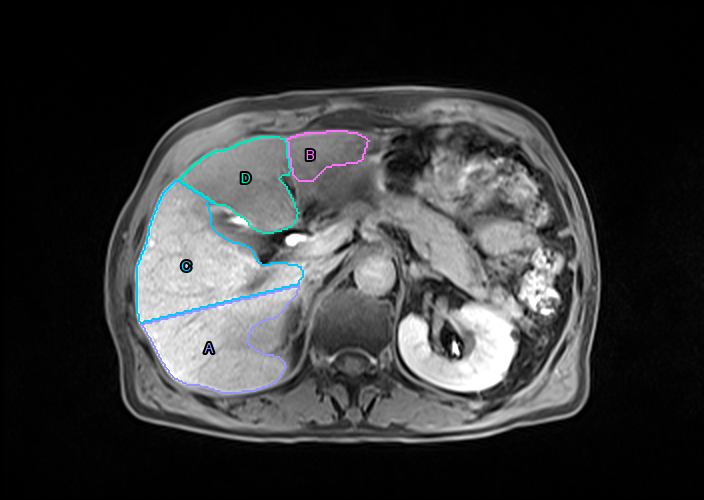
Hepatobiliary-phase MRI of the liver with Gd-EOB-DTPA, axial image, with regions outlined and lettered.
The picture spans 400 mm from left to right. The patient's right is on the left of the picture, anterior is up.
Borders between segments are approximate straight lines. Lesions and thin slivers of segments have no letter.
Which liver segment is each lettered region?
A: Couinaud segment VI
B: Couinaud segment III
C: Couinaud segment V
D: Couinaud segment IV